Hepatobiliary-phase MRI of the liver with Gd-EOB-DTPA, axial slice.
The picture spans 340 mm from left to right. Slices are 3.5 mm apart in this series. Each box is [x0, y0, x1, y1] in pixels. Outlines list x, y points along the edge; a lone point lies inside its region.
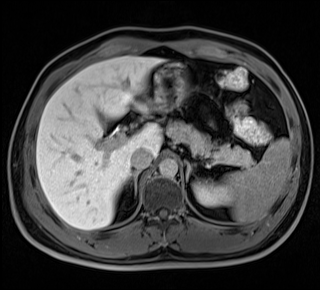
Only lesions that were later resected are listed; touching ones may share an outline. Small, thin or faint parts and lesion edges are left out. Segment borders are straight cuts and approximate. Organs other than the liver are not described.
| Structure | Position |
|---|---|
| segment I (caudate lobe) | (150, 138) |
| segment III (left lateral section, inferior) | (138, 67) |
| segment IV (left medial section) | (105, 85) |
| segment V (right anterior section, inferior) | (69, 128) |
| segment VI (right posterior section, inferior) | (82, 192) |
This slice passes through no resected lesion.